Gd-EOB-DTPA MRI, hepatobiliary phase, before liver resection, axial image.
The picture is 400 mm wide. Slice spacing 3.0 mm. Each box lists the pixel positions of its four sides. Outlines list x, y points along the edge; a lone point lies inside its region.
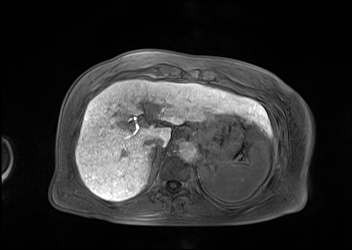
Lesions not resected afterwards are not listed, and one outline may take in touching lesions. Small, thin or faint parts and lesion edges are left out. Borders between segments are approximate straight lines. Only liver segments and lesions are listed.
S1 lies at (164, 133). S2 lies at (180, 103). S4 lies at (127, 96). S7 lies at (117, 173). S8 is seen at (102, 127).